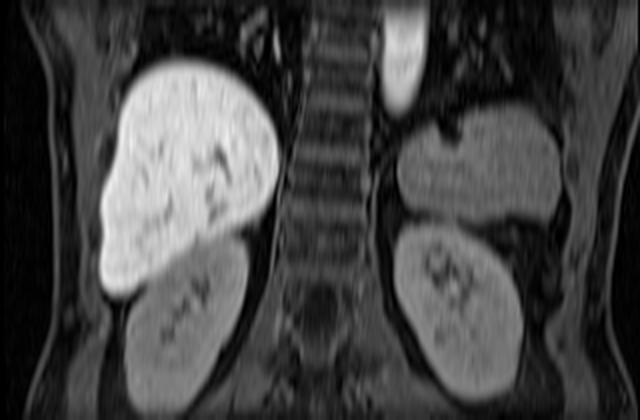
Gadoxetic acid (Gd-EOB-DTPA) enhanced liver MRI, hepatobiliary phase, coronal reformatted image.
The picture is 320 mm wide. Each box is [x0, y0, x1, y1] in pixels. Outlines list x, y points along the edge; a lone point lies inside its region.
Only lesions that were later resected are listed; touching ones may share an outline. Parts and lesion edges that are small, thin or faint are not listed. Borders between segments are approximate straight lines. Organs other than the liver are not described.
Findings:
- Segment 6: [98, 146, 279, 300]
- Segment 7: [114, 63, 275, 146]
No resected lesion lies on this slice.